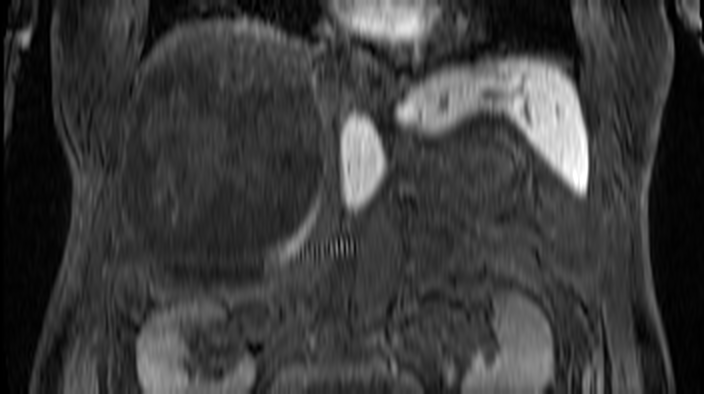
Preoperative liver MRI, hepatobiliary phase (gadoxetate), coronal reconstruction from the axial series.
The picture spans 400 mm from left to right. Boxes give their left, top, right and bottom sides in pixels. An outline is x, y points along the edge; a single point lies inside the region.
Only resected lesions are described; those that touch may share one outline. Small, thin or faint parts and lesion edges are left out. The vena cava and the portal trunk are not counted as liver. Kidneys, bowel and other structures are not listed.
{"liver": "outline (191, 18) (272, 25) (289, 43) (300, 43) (299, 60) (311, 63) (333, 124) (333, 158) (311, 238) (285, 266) (289, 275) (252, 301) (225, 301) (212, 288) (173, 288) (182, 301) (151, 301) (164, 290) (152, 287) (156, 278) (146, 264) (132, 263) (136, 253) (120, 226) (122, 136) (144, 56) (163, 31) and outline (349, 111) (362, 111) (369, 118) (381, 136) (383, 158) (387, 161) (383, 183) (373, 192) (373, 201) (363, 204) (360, 214) (351, 214) (340, 195) (340, 130) (342, 118) and outline (505, 55) (546, 55) (569, 75) (587, 130) (589, 177) (584, 196) (566, 189) (556, 173) (548, 170) (548, 161) (540, 158) (524, 140) (518, 124) (502, 110) (481, 110) (468, 122) (455, 122) (438, 134) (429, 134) (416, 122) (394, 121) (398, 100) (424, 86) (435, 74) (448, 74) (451, 68) (482, 68) (485, 62) (502, 62)", "spleen": "outline (557, 203) (564, 203) (565, 207) (570, 209) (573, 215) (577, 216) (579, 238) (576, 245) (571, 245) (570, 241) (564, 238) (562, 232) (562, 223) (560, 220) (560, 210) (556, 207)", "hepatic lesion": "outline (177, 31) (278, 37) (275, 47) (319, 81) (315, 90) (331, 136) (329, 177) (305, 232) (273, 266) (279, 281) (252, 301) (225, 301) (212, 288) (173, 288) (182, 301) (151, 301) (164, 290) (120, 220) (120, 161) (144, 69); 166 mm across on this slice; hypointense relative to the liver"}